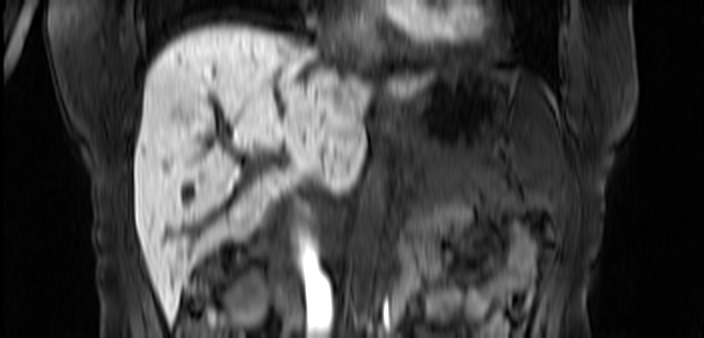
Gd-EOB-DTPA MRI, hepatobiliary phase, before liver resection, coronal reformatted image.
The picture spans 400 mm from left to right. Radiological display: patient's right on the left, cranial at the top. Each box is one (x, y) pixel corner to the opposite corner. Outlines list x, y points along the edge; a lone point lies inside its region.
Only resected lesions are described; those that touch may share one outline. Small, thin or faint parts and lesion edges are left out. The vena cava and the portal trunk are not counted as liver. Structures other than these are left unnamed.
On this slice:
- Liver: outline 219,16 274,26 315,48 315,69 336,69 341,79 433,83 420,94 388,90 367,101 361,117 367,146 351,194 332,194 290,152 245,157 241,174 288,169 285,188 244,242 219,242 201,254 168,326 136,230 134,159 144,85 171,37
- Spleen: (514, 85) to (559, 184)
No lesion that was later resected is cut by this slice.